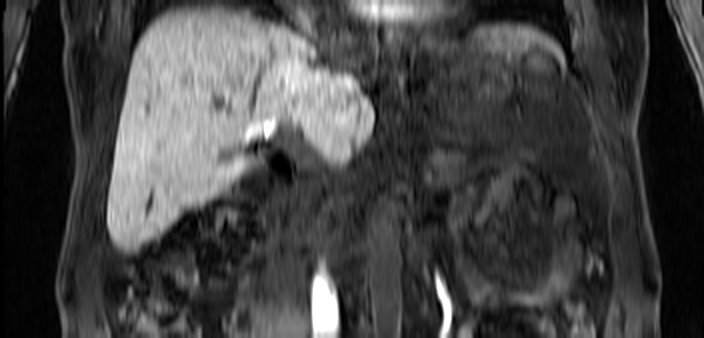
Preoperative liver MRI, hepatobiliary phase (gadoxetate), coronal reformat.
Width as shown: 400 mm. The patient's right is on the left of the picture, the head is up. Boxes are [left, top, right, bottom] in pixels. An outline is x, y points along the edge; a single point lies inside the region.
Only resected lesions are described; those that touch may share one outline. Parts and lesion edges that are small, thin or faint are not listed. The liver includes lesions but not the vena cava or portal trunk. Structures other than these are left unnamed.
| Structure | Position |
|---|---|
| liver | [108, 0, 373, 247] |
No lesion that was later resected is cut by this slice.